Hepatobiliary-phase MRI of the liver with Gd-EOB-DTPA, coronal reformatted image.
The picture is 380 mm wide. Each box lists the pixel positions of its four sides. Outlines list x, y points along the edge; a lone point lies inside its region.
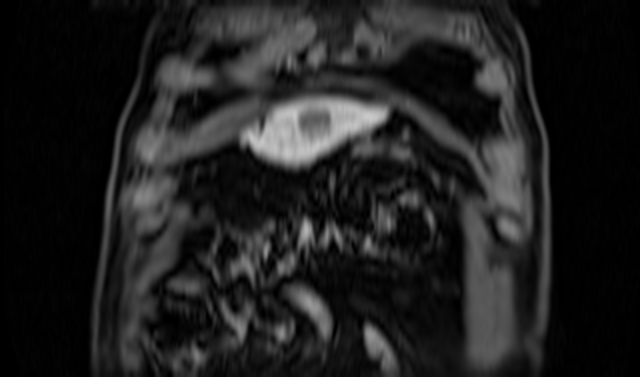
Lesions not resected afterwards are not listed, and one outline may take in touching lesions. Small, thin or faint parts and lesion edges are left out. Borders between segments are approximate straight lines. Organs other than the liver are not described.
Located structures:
- Segment II (left lateral section, superior): outline (303, 94) (340, 94) (343, 100) (376, 100) (379, 106) (385, 107) (385, 116) (387, 122) (275, 123) (274, 119) (280, 118) (282, 113) (288, 110) (289, 106) (294, 106) (296, 101) (302, 98)
- Segment III (left lateral section, inferior): left=248, top=123, right=377, bottom=170
- Segment IV (left medial section): outline (247, 124) (261, 124) (261, 129) (259, 134) (249, 134) (247, 136) (245, 145) (243, 146) (242, 142) (238, 139) (238, 131) (244, 130) and outline (287, 94) (300, 94) (301, 98) (297, 99) (294, 105) (289, 105) (287, 110) (281, 113) (280, 117) (275, 117) (273, 122) (270, 117) (265, 117) (264, 113) (272, 104) (272, 101) (284, 100)
- Hepatic lesion: left=298, top=106, right=331, bottom=134; in segment II, extending into segment III; longest diameter 23 mm here; hypointense relative to the liver